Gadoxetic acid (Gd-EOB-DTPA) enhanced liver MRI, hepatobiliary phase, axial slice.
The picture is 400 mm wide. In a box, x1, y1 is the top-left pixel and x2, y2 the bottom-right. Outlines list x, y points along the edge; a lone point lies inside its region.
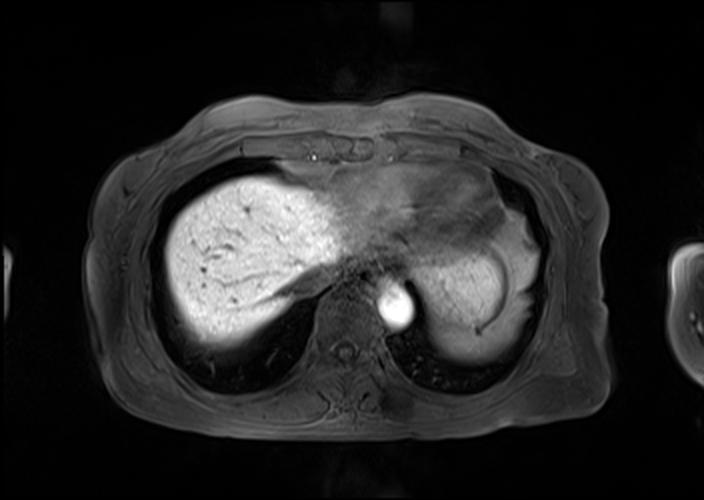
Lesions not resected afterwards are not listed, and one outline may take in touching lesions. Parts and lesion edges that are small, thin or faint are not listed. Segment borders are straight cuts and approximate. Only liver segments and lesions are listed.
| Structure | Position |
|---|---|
| segment 2 | (327, 239) and (467, 291) |
| segment 4 | (276, 220) |
| segment 7 | (227, 321) |
| segment 8 | (204, 266) |